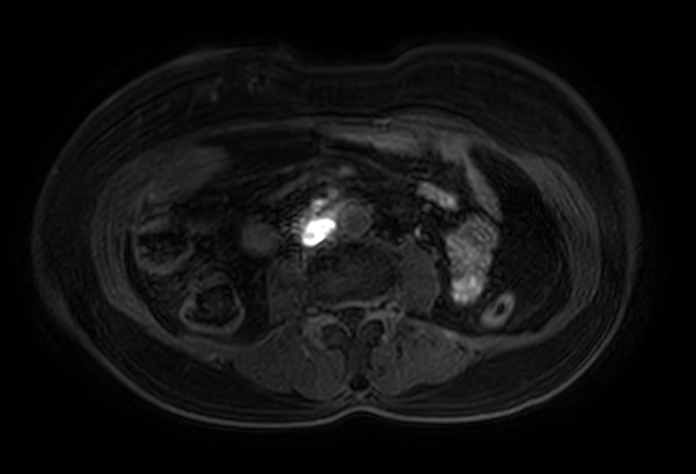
Preoperative liver MRI, hepatobiliary phase (gadoxetate), axial slice.
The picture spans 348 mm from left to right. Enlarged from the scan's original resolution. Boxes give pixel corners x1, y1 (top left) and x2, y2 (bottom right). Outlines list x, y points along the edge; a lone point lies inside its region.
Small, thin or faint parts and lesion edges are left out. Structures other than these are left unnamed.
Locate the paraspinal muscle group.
The right paraspinal muscle group occupies x1=236 y1=326 x2=343 y2=397. The left paraspinal muscle group is seen at x1=372 y1=322 x2=465 y2=391.